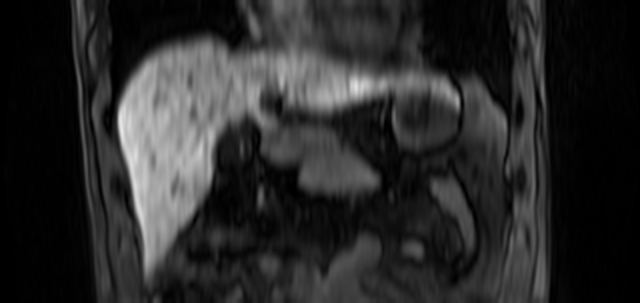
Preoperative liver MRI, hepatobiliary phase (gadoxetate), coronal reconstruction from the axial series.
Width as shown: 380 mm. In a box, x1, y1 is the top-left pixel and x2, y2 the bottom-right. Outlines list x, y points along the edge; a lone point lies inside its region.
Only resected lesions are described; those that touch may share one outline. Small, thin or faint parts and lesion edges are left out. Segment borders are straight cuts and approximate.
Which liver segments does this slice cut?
Couinaud segments II, III, IV, V and VIII.
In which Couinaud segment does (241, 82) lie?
Couinaud segment IV.
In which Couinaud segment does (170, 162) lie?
Couinaud segment V.